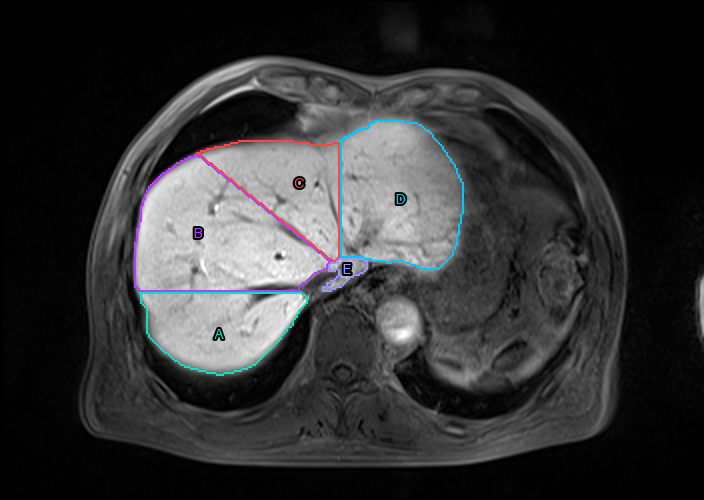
Hepatobiliary-phase MRI of the liver with Gd-EOB-DTPA, axial slice, with regions outlined and lettered.
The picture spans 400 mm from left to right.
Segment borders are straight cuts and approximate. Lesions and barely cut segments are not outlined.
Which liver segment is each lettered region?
A: segment VII
B: segment VIII
C: segment IV
D: segment II
E: segment I